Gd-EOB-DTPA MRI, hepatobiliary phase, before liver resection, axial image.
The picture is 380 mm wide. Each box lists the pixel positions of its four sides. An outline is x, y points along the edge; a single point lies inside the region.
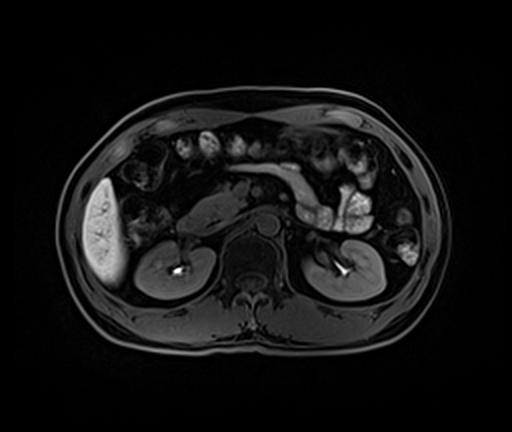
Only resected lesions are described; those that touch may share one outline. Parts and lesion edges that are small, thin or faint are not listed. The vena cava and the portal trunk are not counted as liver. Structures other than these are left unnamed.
The liver lies at outline (104, 178) (109, 178) (115, 229) (123, 254) (121, 277) (113, 285) (106, 285) (94, 273) (94, 268) (84, 253) (86, 208) (98, 182). Right back muscle group (paraspinal): outline (210, 296) (219, 300) (222, 308) (231, 308) (234, 304) (247, 306) (247, 315) (237, 333) (217, 337) (154, 337) (140, 329) (134, 321) (134, 316) (138, 314) (183, 314) (190, 306) (203, 302). The left back muscle group (paraspinal) is seen at outline (286, 298) (303, 302) (334, 320) (344, 316) (367, 316) (371, 318) (371, 325) (357, 337) (341, 341) (298, 341) (280, 337) (264, 329) (263, 323) (258, 323) (256, 306) (269, 302) (279, 308).
This slice passes through no resected lesion.